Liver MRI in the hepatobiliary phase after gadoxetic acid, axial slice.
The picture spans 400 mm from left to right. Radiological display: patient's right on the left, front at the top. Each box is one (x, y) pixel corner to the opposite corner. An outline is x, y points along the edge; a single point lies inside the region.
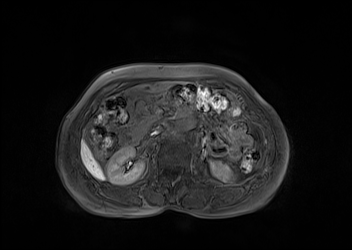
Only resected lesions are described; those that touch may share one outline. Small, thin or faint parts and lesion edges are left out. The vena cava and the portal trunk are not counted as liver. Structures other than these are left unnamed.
The liver is seen at outline 82,139 83,142 90,150 91,154 96,160 97,163 101,168 101,170 103,171 104,179 100,179 94,176 89,171 85,163 83,161 81,156 81,140. Right back muscle group (paraspinal): (127, 195). The left back muscle group (paraspinal) lies at (198, 194).
No lesion that was later resected is cut by this slice.